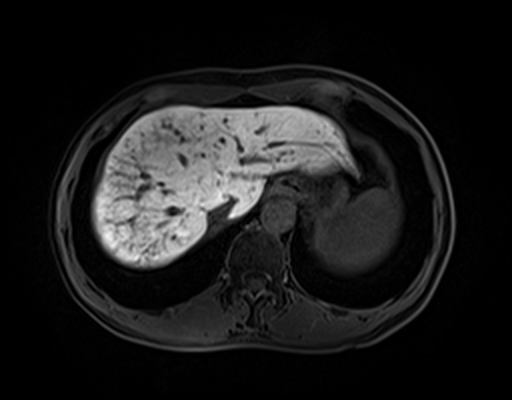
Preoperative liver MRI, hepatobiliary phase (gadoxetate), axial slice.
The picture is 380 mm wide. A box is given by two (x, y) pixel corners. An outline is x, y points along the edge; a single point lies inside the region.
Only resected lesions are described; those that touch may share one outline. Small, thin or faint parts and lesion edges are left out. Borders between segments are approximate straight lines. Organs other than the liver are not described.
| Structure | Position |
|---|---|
| Couinaud segment I | (224, 176)-(263, 217) |
| Couinaud segment II | (224, 106)-(357, 177) |
| Couinaud segment IV | outline (172, 106) (223, 108) (225, 127) (237, 156) (237, 175) (225, 182) (223, 193) (194, 171) (165, 143) (137, 127) (132, 127) (142, 116) |
| Couinaud segment VII | (94, 210)-(207, 265) |
| Couinaud segment VIII | outline (130, 128) (137, 128) (165, 144) (208, 184) (217, 188) (225, 196) (225, 201) (207, 211) (94, 209) (94, 198) (104, 175) (106, 160) (112, 148) |